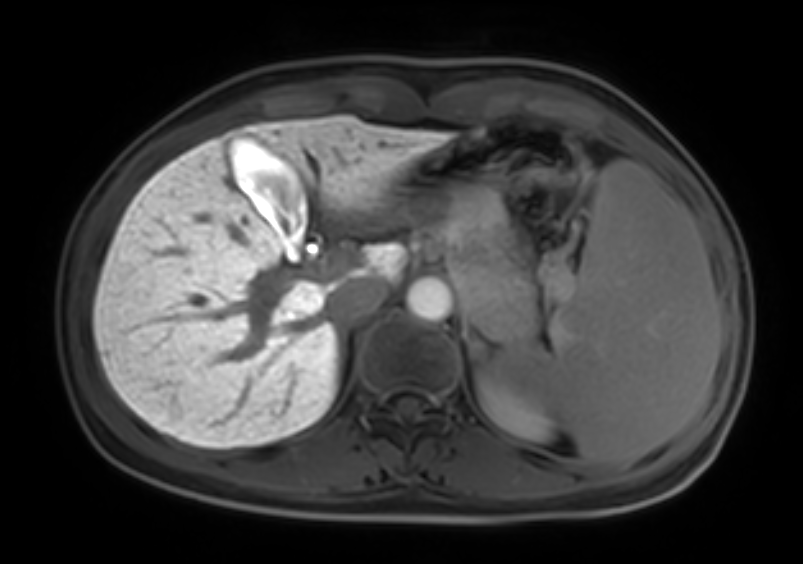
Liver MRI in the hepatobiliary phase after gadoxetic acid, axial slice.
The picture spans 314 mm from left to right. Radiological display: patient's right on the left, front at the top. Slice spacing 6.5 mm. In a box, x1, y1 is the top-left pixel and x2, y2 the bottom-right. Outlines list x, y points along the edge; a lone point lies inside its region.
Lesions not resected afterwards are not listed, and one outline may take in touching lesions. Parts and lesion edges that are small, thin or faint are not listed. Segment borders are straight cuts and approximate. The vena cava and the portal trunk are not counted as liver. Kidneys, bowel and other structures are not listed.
{"liver": "outline 210,142 220,148 227,184 279,243 277,258 255,274 237,303 248,322 250,343 266,338 276,310 301,282 322,291 313,318 331,328 335,341 334,388 324,412 295,432 255,445 203,446 150,424 110,382 94,332 102,270 128,207 160,170 and outline 335,115 373,125 441,132 446,139 401,167 373,198 347,205 325,191 320,166 309,151 298,164 258,130 266,124 and outline 376,243 394,243 401,247 403,251 403,261 401,268 396,275 392,277 386,277 366,269 366,249 368,246", "spleen": "outline 612,164 642,168 689,222 712,281 716,348 703,390 678,424 642,450 597,460 581,446 558,401 535,380 535,366 558,357 559,321 581,287 585,249 597,217 597,187"}
This slice passes through no resected lesion.